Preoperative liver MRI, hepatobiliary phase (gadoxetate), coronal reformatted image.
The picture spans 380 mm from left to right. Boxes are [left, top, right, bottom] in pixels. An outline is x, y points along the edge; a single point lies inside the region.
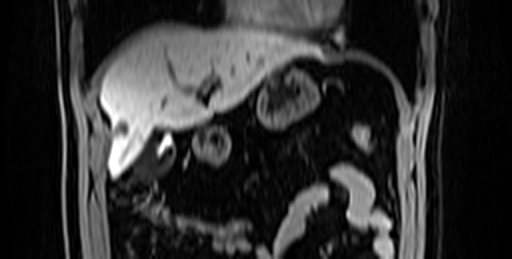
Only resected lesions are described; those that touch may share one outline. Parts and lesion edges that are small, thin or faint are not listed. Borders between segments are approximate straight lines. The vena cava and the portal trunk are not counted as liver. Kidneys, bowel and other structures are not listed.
Liver: outline 155,24 178,24 202,32 235,32 237,28 286,32 317,45 321,55 286,60 267,72 237,104 211,112 199,124 153,128 137,156 114,176 108,164 114,126 100,99 102,82 112,57 126,41. The focal liver lesion is seen at outline 121,117 124,117 127,122 127,136 126,137 113,137 112,134 116,128 116,122 119,121, located in Couinaud segment V, longest diameter 17 mm here, hypointense relative to the liver.